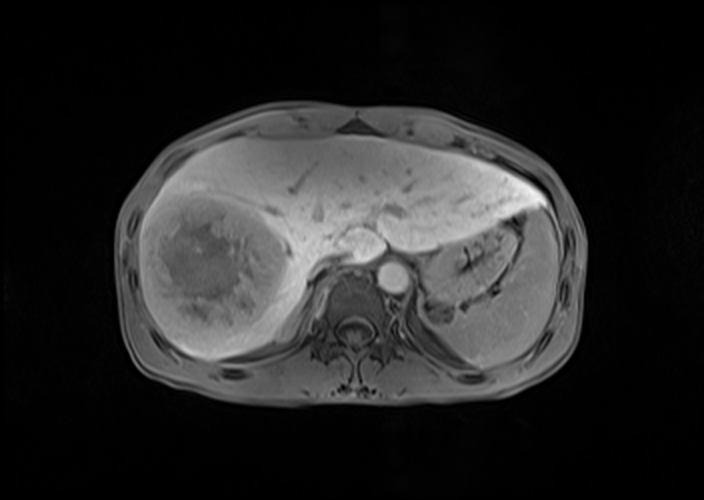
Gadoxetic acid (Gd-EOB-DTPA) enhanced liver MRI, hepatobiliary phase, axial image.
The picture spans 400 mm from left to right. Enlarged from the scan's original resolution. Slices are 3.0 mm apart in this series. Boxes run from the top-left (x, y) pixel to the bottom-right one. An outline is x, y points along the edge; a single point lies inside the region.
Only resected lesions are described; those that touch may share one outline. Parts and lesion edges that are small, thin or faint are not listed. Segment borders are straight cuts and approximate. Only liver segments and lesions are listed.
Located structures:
- Segment I: (360, 245)
- Segment II: (428, 196)
- Segment IV: (336, 174)
- Segment VII: (217, 286)
- Segment VIII: (226, 176)
- Hepatic lesion: (140, 194) to (287, 333); lying in segment VII; measuring 85 mm on this slice; darker than the surrounding parenchyma